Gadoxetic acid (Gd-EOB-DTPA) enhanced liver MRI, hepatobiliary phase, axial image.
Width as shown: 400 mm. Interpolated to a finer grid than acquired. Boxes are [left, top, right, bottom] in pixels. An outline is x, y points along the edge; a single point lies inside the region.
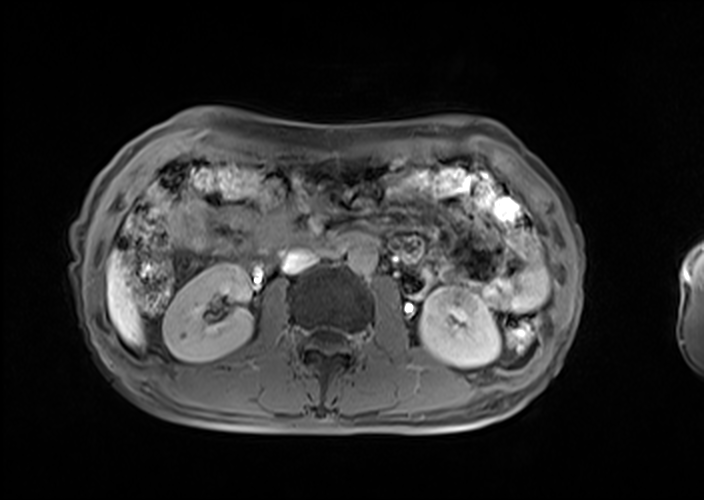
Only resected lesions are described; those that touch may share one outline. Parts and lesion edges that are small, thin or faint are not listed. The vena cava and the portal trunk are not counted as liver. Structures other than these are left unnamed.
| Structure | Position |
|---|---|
| liver | [106, 250, 143, 345] |
| right paraspinal muscle group (erector spinae) | (274, 386) |
| left paraspinal muscle group (erector spinae) | [328, 362, 463, 415] |